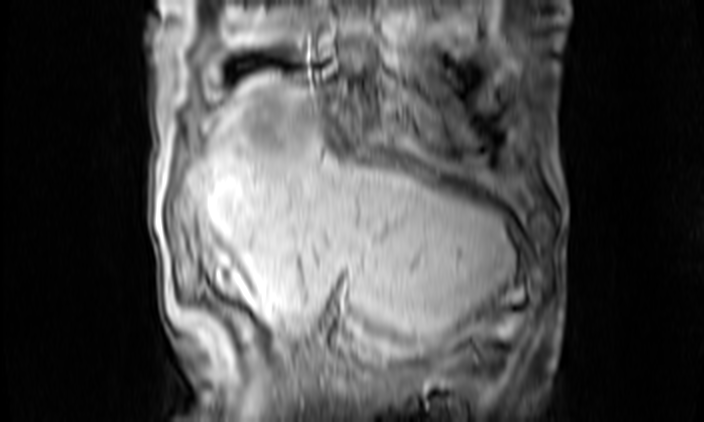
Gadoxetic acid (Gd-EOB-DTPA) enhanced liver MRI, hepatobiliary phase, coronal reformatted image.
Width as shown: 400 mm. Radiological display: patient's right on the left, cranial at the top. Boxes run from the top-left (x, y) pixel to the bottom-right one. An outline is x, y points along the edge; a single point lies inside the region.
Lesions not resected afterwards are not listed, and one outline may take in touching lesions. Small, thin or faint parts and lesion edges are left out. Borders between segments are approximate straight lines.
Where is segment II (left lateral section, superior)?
Outline 390,174 410,174 429,190 450,190 464,200 488,206 495,225 509,238 509,252 364,252 382,230.
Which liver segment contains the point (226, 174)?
Segment VIII (right anterior section, superior).
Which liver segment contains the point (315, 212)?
Segment IV (left medial section).
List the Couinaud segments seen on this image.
Segments II, III, IV and VIII.
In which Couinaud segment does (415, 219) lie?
Segment II (left lateral section, superior).